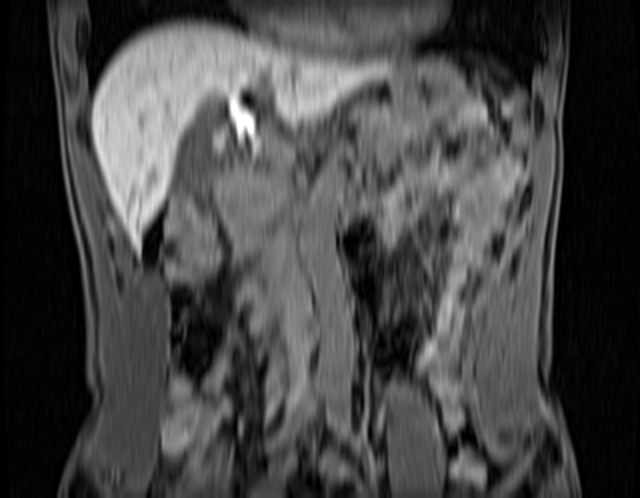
Gd-EOB-DTPA MRI, hepatobiliary phase, before liver resection, coronal reformat.
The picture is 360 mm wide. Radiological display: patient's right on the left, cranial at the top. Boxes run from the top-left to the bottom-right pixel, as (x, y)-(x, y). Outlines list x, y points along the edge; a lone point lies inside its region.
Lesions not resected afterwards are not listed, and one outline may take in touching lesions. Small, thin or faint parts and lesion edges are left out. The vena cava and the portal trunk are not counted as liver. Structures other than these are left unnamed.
The liver lies at outline (177, 19) (208, 19) (243, 37) (266, 37) (281, 56) (352, 56) (355, 62) (393, 66) (384, 74) (365, 74) (366, 86) (357, 86) (332, 117) (317, 117) (314, 123) (285, 123) (274, 99) (255, 99) (248, 111) (189, 123) (175, 150) (167, 203) (159, 204) (145, 225) (139, 260) (114, 216) (94, 154) (90, 101) (127, 37) (174, 25). The spleen occupies outline (509, 100) (523, 101) (522, 105) (515, 107) (517, 117) (521, 119) (523, 125) (531, 126) (525, 138) (524, 148) (517, 148) (512, 141) (514, 135) (512, 126) (517, 124) (518, 118) (504, 116). Hepatic lesion: (134, 112)-(147, 130), 11 mm across on this slice, hypointense to the surrounding liver.